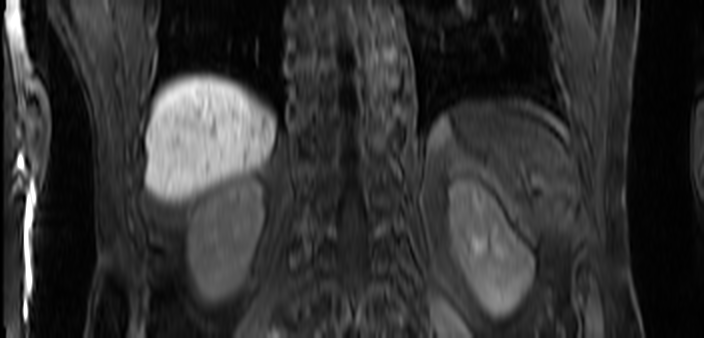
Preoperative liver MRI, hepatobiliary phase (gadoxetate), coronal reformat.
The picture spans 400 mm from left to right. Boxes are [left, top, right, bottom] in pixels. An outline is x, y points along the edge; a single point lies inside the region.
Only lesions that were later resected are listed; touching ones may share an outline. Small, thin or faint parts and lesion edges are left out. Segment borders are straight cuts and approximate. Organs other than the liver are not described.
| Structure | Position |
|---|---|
| segment VI (right posterior section, inferior) | (180, 164) |
| segment VII (right posterior section, superior) | (202, 104) |
No resected lesion lies on this slice.